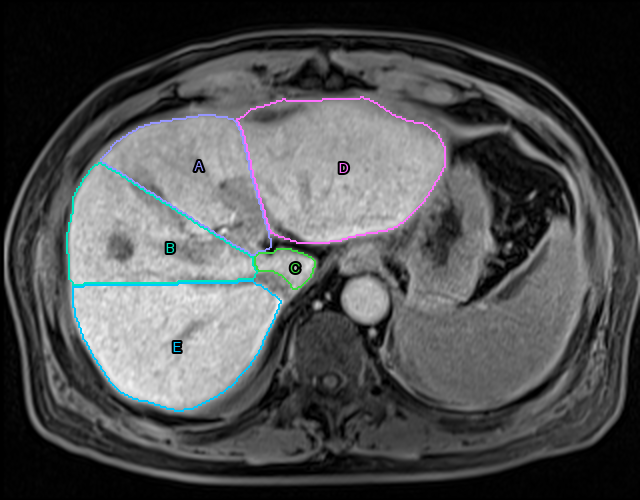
Gd-EOB-DTPA MRI, hepatobiliary phase, before liver resection, axial image, with regions outlined and lettered.
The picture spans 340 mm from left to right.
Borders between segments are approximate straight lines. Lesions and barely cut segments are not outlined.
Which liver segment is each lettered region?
A: segment IV (left medial section)
B: segment VIII (right anterior section, superior)
C: segment I (caudate lobe)
D: segment II (left lateral section, superior)
E: segment VII (right posterior section, superior)